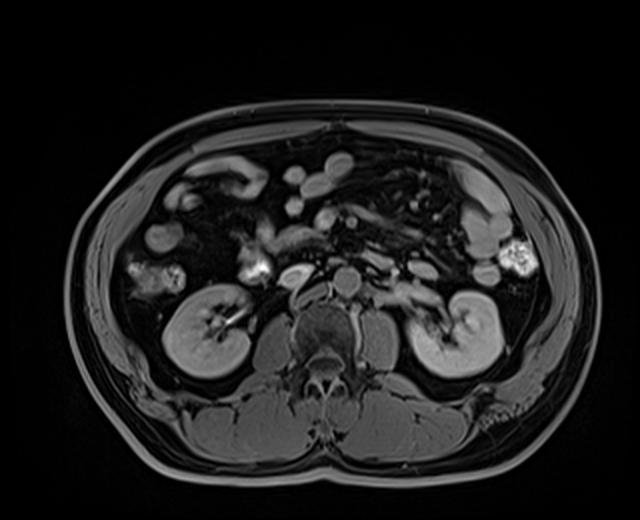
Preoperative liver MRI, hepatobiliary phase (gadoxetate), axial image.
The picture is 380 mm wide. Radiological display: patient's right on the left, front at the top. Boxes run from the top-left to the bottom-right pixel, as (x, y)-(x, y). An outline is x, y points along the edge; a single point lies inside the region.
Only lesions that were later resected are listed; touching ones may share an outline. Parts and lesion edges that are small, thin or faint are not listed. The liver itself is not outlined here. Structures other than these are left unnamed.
Located structures:
- Right paraspinal musculature: outline (268, 388) (289, 392) (285, 403) (294, 416) (300, 402) (308, 398) (319, 408) (313, 429) (307, 432) (311, 443) (299, 455) (224, 457) (192, 437) (190, 424) (208, 408) (231, 408) (235, 422) (240, 414) (234, 406)
- Left paraspinal musculature: outline (374, 390) (455, 412) (465, 422) (463, 439) (453, 447) (427, 457) (388, 459) (344, 451) (340, 445) (342, 434) (336, 429) (332, 417) (332, 404) (342, 396) (361, 400) (366, 392)